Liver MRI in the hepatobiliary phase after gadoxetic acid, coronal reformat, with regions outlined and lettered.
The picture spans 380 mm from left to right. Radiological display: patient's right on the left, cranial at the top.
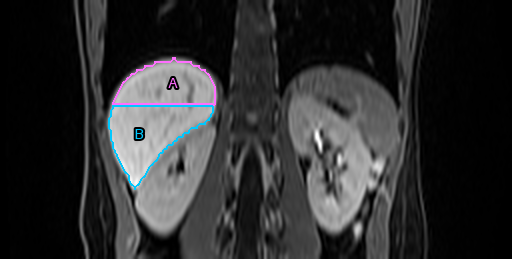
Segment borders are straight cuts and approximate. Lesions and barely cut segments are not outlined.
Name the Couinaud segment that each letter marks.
A: S7
B: S6